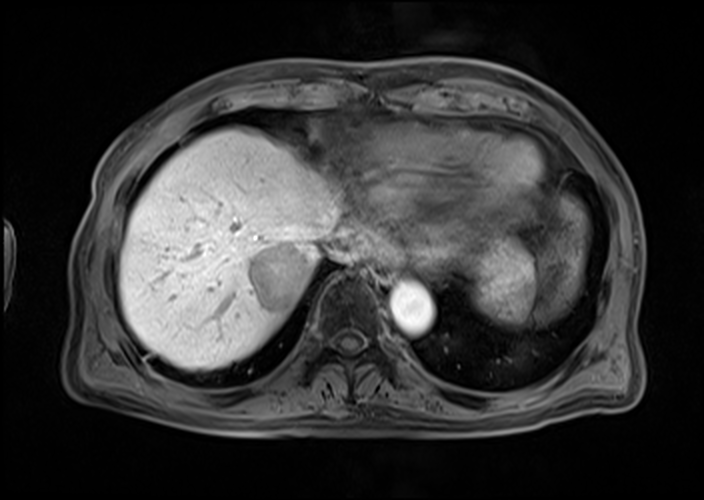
Liver MRI in the hepatobiliary phase after gadoxetic acid, transverse slice.
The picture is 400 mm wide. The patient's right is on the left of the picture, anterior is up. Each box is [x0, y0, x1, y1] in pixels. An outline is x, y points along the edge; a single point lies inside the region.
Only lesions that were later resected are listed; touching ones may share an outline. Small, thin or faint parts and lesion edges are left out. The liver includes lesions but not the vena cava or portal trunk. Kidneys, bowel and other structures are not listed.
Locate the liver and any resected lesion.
The liver occupies outline 224,130 259,134 266,142 281,146 302,170 319,172 337,196 339,215 329,233 323,234 323,243 317,244 319,261 309,285 281,325 251,355 208,371 170,363 132,333 120,303 118,252 128,212 154,172 182,148 and point (509, 269). Lesion: outline 282,244 297,246 309,262 309,271 295,305 285,313 270,313 254,295 254,284 248,275 250,260 262,248, longest diameter 42 mm here, hypointense to the surrounding liver.